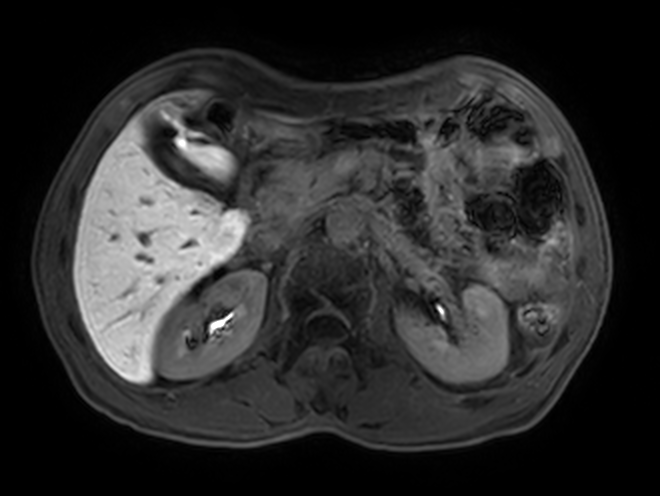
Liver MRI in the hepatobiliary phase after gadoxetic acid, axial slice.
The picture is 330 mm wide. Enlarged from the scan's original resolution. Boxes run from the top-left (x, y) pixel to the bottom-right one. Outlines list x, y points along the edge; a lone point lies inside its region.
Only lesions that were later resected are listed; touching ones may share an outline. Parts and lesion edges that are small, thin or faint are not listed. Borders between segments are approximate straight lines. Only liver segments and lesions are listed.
Anatomy and findings:
- Segment V (right anterior section, inferior): outline 130,122 139,124 143,151 166,178 182,188 209,196 222,212 243,216 243,233 231,253 74,263 78,224 88,186 106,150
- Segment VI (right posterior section, inferior): outline 228,254 182,291 161,316 151,342 149,379 126,379 106,363 80,313 74,264